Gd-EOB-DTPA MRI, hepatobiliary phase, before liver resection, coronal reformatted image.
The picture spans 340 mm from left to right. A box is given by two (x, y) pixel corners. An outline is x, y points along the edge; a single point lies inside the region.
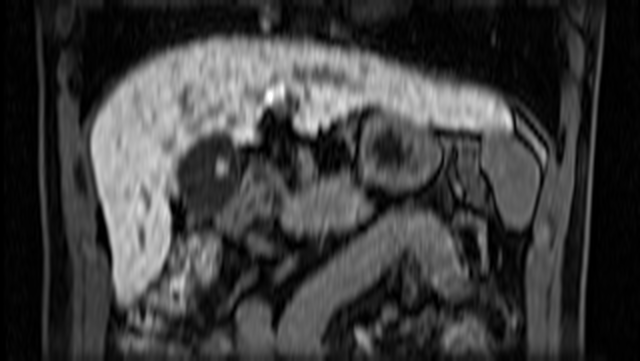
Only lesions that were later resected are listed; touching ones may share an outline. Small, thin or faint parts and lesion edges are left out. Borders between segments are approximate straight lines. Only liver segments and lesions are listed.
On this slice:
- S2: outline (299, 45) (334, 45) (337, 51) (382, 56) (385, 62) (424, 73) (427, 79) (476, 85) (479, 90) (490, 90) (505, 111) (387, 112) (384, 106) (353, 106) (350, 112) (299, 112) (294, 100)
- S3: outline (297, 112) (341, 113) (341, 117) (331, 117) (328, 123) (319, 123) (310, 133) (308, 129) (296, 128) (294, 119) and outline (505, 112) (509, 114) (506, 129) (449, 129) (446, 123) (413, 123) (410, 117) (400, 117) (400, 113)
- S4: outline (222, 34) (240, 34) (242, 39) (276, 39) (279, 45) (297, 46) (293, 100) (290, 96) (288, 101) (274, 101) (272, 106) (261, 108) (255, 119) (254, 140) (233, 140) (218, 122) (222, 100)
- S5: outline (93, 129) (215, 130) (214, 134) (201, 134) (179, 159) (175, 190) (169, 198) (169, 246) (161, 269) (145, 283) (143, 291) (135, 292) (126, 304) (119, 304) (116, 297) (106, 215) (92, 162)
- S8: outline (205, 34) (221, 34) (218, 129) (94, 128) (100, 108) (131, 68) (138, 68) (149, 56) (168, 51) (171, 45) (186, 45) (189, 39) (203, 39)
No lesion that was later resected is cut by this slice.